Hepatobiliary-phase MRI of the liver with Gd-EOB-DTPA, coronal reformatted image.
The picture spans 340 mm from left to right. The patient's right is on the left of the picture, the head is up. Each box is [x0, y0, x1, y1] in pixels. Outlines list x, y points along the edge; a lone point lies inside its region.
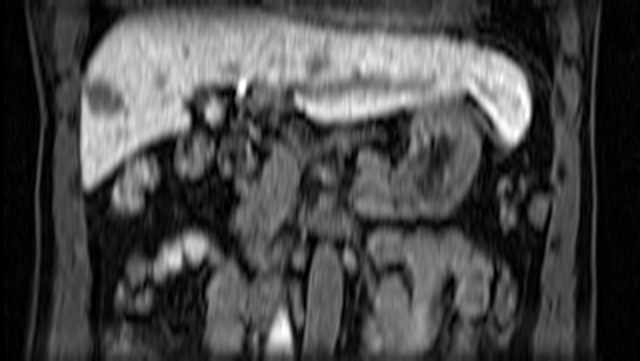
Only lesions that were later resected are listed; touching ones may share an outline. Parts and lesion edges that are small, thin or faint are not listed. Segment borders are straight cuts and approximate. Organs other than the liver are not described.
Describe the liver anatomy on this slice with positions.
S2 lies at outline 301,28 428,34 430,39 454,39 457,45 478,45 481,51 494,51 512,62 523,74 527,94 477,95 474,89 455,89 452,95 296,95 298,86 286,80 300,54. S3 is seen at outline 296,96 427,96 427,100 406,101 404,106 389,106 386,112 365,112 363,117 310,117 304,106 296,105 and outline 527,95 529,117 525,128 514,140 507,140 480,96. S4: outline 232,6 242,6 245,11 266,11 269,17 290,17 293,23 311,24 299,29 299,54 284,84 234,83. S5 is seen at outline 185,112 189,114 186,129 179,129 176,134 161,134 158,140 137,146 94,185 84,184 80,156 82,113. S8: outline 141,6 231,6 233,83 193,89 183,102 184,112 82,112 82,86 98,46 115,23. The liver lesion is seen at outline 91,73 110,73 113,83 123,91 127,111 121,117 86,117 88,102 82,86, located in S8, longest diameter 28 mm here, hypointense relative to the liver.